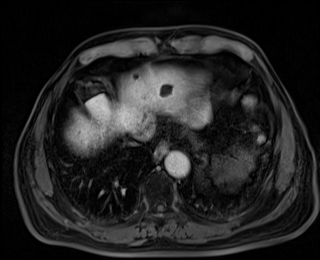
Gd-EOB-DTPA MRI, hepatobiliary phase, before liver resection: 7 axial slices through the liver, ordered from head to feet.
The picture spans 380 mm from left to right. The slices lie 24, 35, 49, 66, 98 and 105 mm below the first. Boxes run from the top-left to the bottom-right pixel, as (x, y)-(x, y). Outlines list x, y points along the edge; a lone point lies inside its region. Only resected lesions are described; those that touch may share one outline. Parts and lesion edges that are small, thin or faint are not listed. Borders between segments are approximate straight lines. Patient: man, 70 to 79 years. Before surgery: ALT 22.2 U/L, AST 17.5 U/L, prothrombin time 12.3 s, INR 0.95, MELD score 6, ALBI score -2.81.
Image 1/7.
Cuts segments II, IV, VII and VIII.
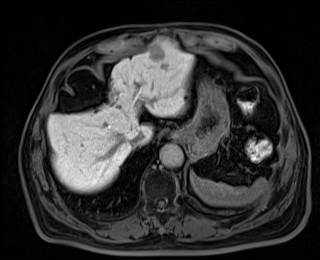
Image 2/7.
Cuts segments I, II, IV, VII and VIII. Liver lesion at (148, 42)-(165, 62), located in segment II, measuring 26 mm on this slice, hypointense to the surrounding liver.
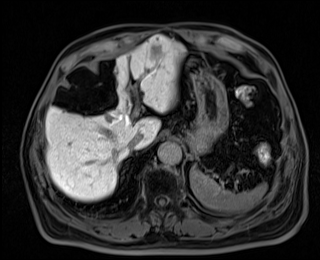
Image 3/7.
Cuts segments I, III, IV, VII and VIII. Liver lesion at (150, 44)-(162, 61), located in segment III, measuring 22 mm on this slice, darker than the surrounding parenchyma.
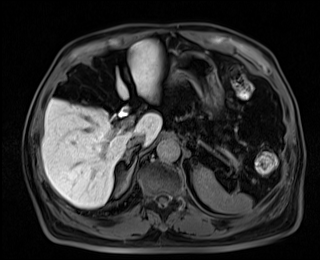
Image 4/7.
Cuts segments I, III, IV, V and VI.
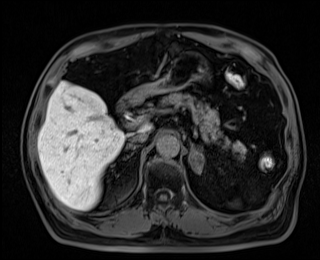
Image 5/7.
Cuts segments I, IV, V and VI.
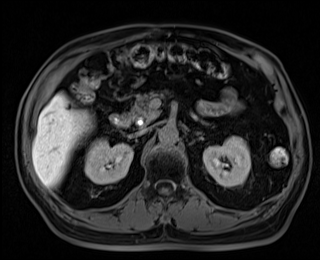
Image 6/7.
Cuts segments V and VI.
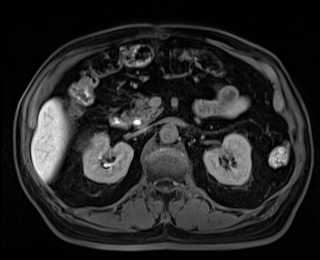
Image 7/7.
Cuts segments V and VI.
Overall: liver lesion in segments II and III, up to 26 mm across; later resected. Pathology after resection: hepatocellular carcinoma. Non-tumoral liver on pathology: fibrosis or cirrhosis.
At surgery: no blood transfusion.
Outcome: no grade B/C post-hepatectomy liver failure.